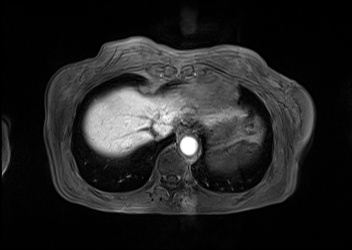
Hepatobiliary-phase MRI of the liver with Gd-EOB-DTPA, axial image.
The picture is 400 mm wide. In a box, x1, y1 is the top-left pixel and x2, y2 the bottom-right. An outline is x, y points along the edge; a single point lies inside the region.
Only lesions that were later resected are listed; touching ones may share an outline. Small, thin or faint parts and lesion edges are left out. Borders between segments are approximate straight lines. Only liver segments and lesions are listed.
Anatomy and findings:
- Segment I: outline 160,124 168,124 169,126 172,127 172,131 168,135 162,138 159,136 159,133 157,130 156,130 156,126
- Segment II: outline 163,99 168,99 177,104 177,115 169,123 157,124
- Segment IV: outline 126,90 134,90 145,96 147,96 149,98 155,98 161,100 155,128 154,128 122,96 121,96 117,92 120,91 125,91
- Segment VII: outline 117,133 150,133 152,137 141,146 126,154 111,155 95,148 87,136 87,134
- Segment VIII: outline 114,92 122,97 153,128 153,130 150,132 86,133 85,123 91,107
No resected lesion lies on this slice.